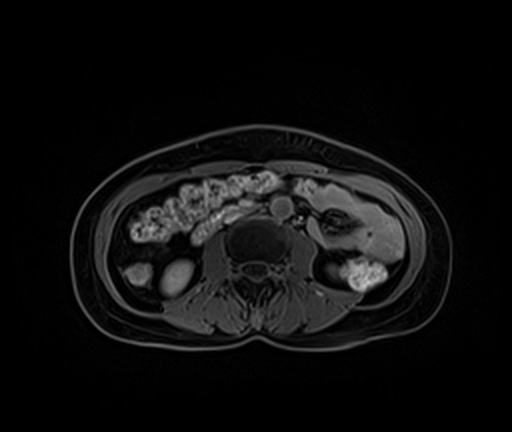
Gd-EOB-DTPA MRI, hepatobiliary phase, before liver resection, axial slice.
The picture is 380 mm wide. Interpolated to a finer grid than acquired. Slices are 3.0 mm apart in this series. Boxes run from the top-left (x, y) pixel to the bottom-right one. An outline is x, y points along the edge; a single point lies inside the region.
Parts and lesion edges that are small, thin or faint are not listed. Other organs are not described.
{"right back muscle group (paraspinal)": "outline 210,286 221,286 223,293 216,289 216,296 229,296 241,304 247,323 239,333 226,333 215,323 209,324 213,328 211,333 198,333 164,321 162,312 166,306 189,302", "left back muscle group (paraspinal)": "outline 290,282 306,294 323,298 326,304 341,304 347,313 335,325 313,333 304,331 305,323 291,333 278,333 275,327 268,329 268,306 272,298 292,295"}